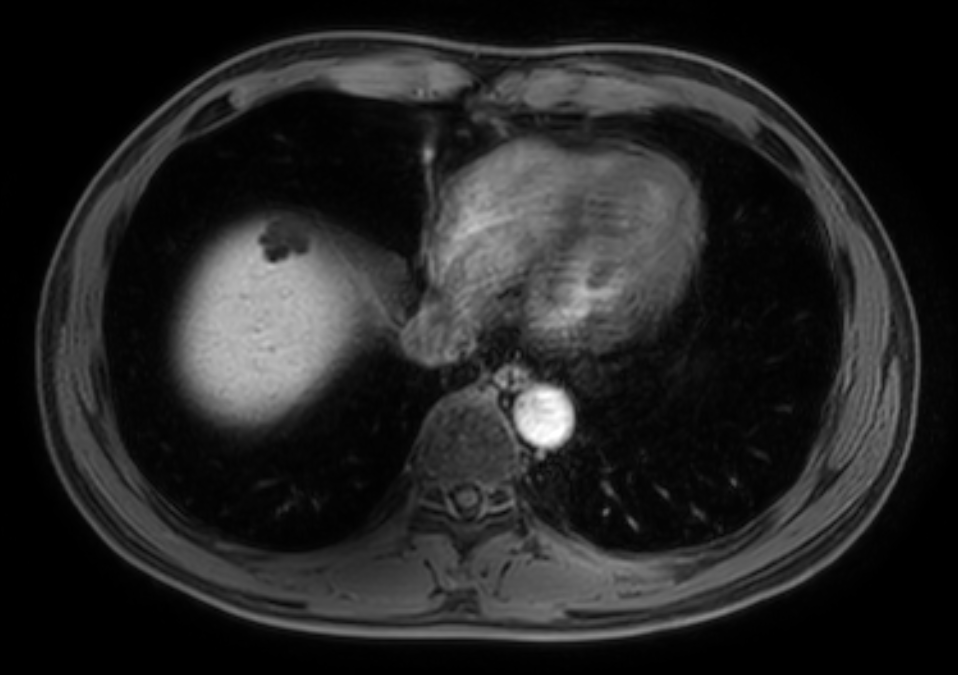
Preoperative liver MRI, hepatobiliary phase (gadoxetate): 9 axial slices through the liver, ordered from head to feet.
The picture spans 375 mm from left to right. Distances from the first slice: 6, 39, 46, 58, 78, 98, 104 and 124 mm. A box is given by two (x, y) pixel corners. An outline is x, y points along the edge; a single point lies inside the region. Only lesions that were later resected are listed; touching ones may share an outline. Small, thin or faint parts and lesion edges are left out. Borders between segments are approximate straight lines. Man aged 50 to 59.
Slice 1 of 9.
Seen here: segments 4, 7 and 8.
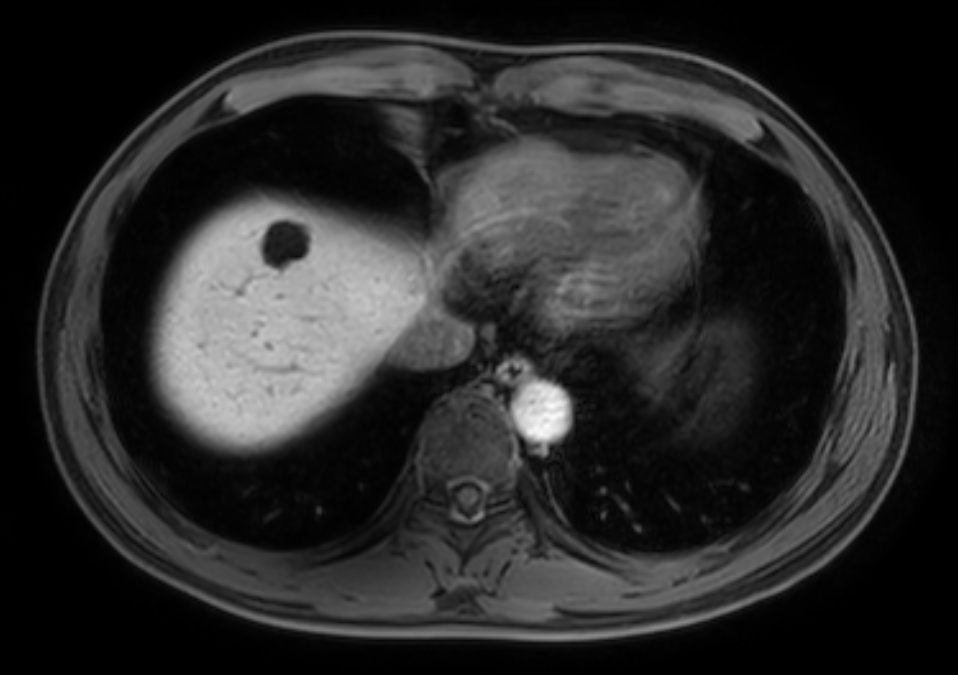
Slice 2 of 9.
Seen here: segments 2, 4, 7 and 8.
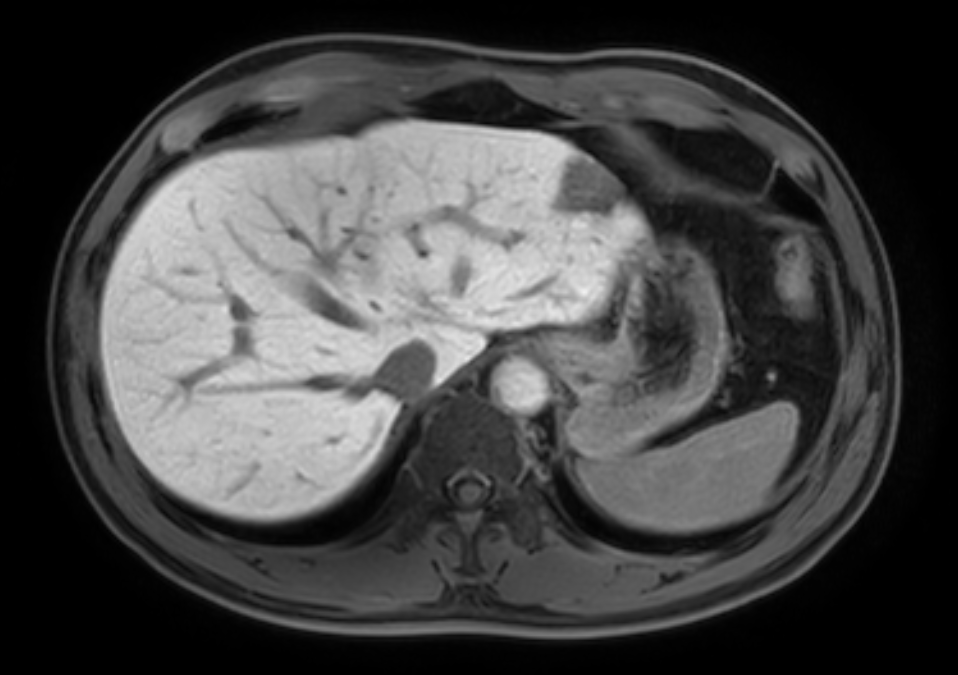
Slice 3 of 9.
Seen here: segments 1, 2, 4, 7 and 8. Hepatic lesion at (552, 158)-(622, 216), lying in segment 2, 29 mm across on this slice, hypointense to the surrounding liver.
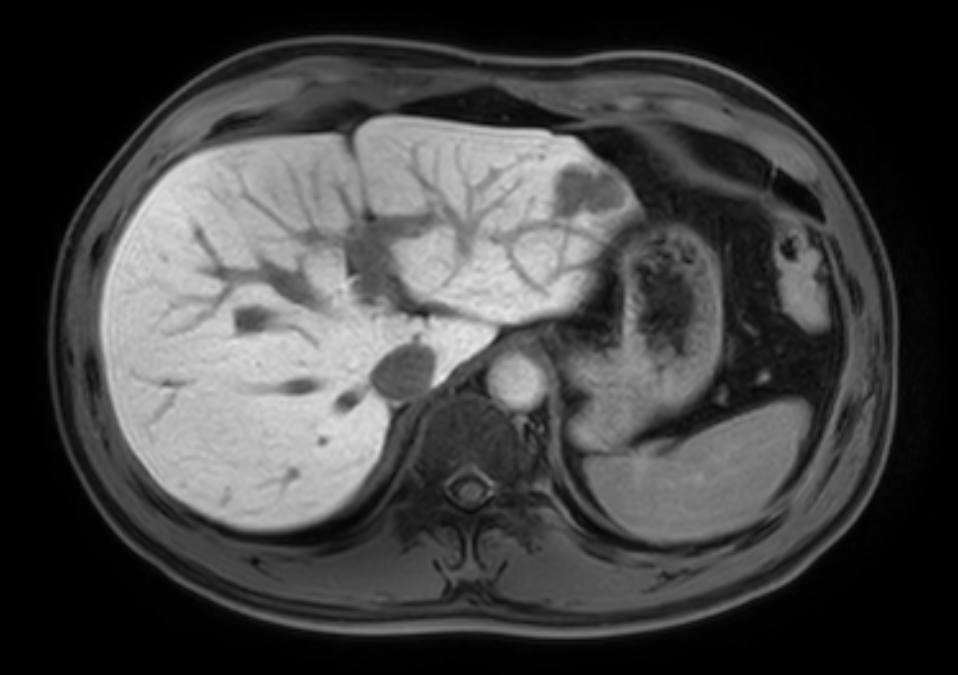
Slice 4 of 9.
Seen here: segments 1, 3, 4, 7 and 8. Hepatic lesion at (553, 163)-(626, 218), in segment 3, longest diameter 30 mm here, hypointense relative to the liver.
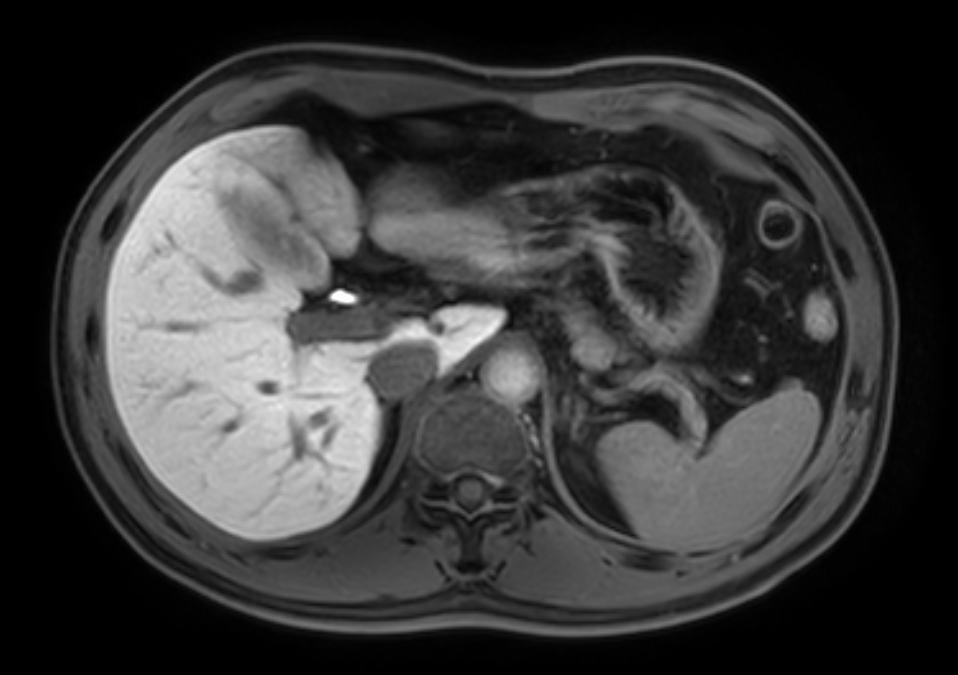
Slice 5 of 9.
Seen here: segments 1, 3, 4, 5 and 6.
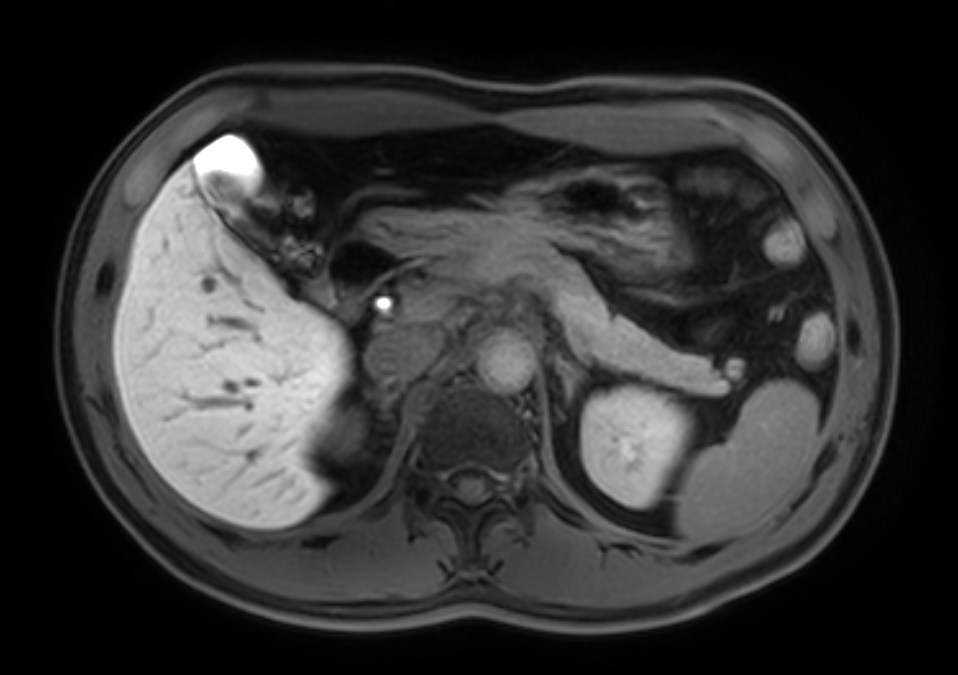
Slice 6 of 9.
Seen here: segments 5 and 6.
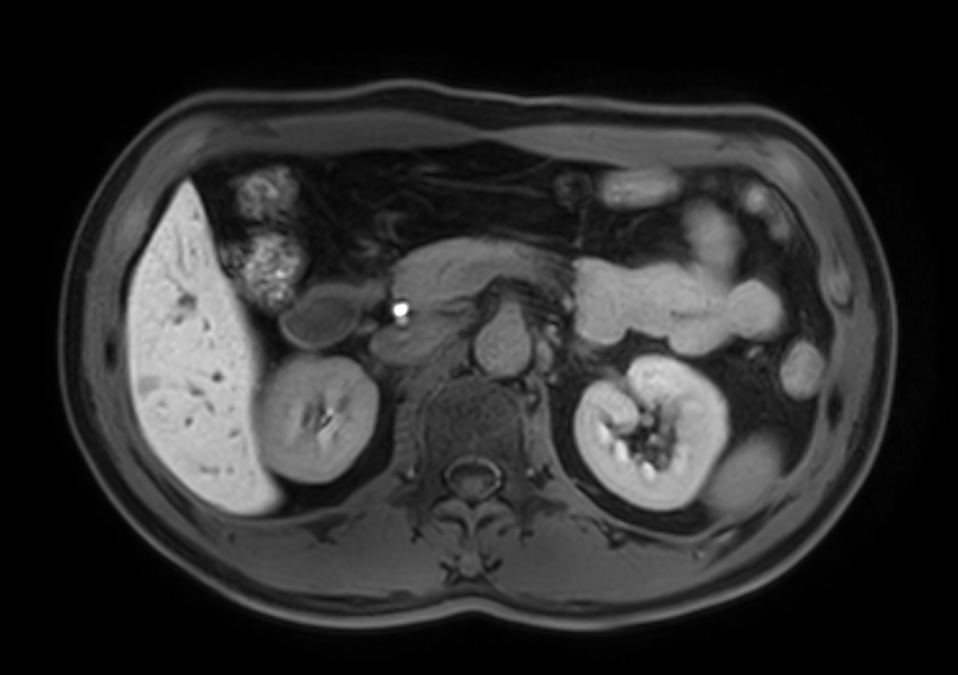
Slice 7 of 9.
Seen here: segments 5 and 6.
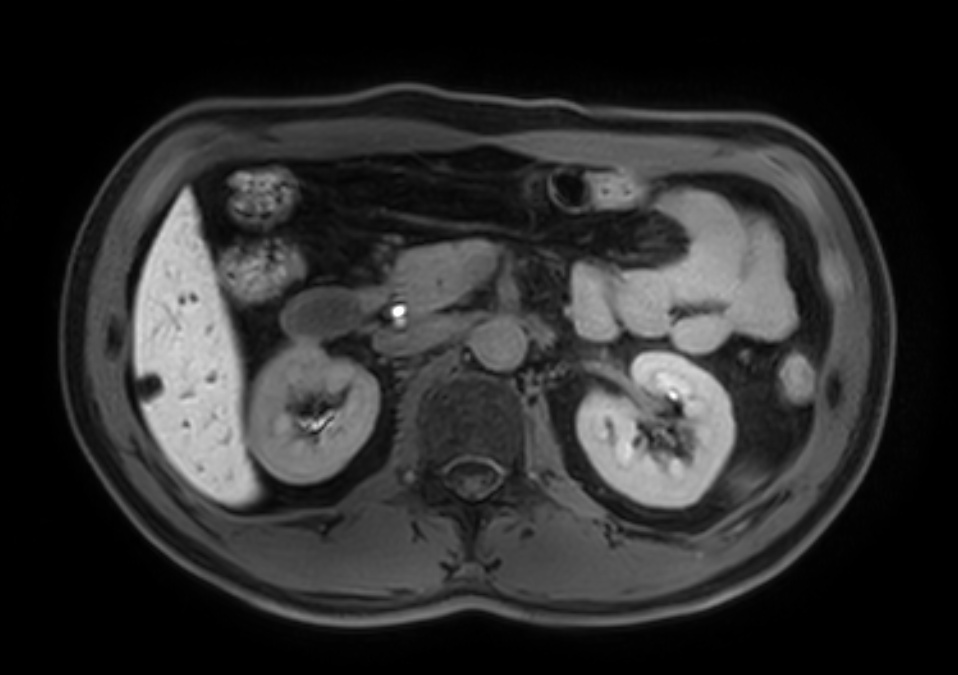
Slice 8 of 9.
Seen here: segments 5 and 6.
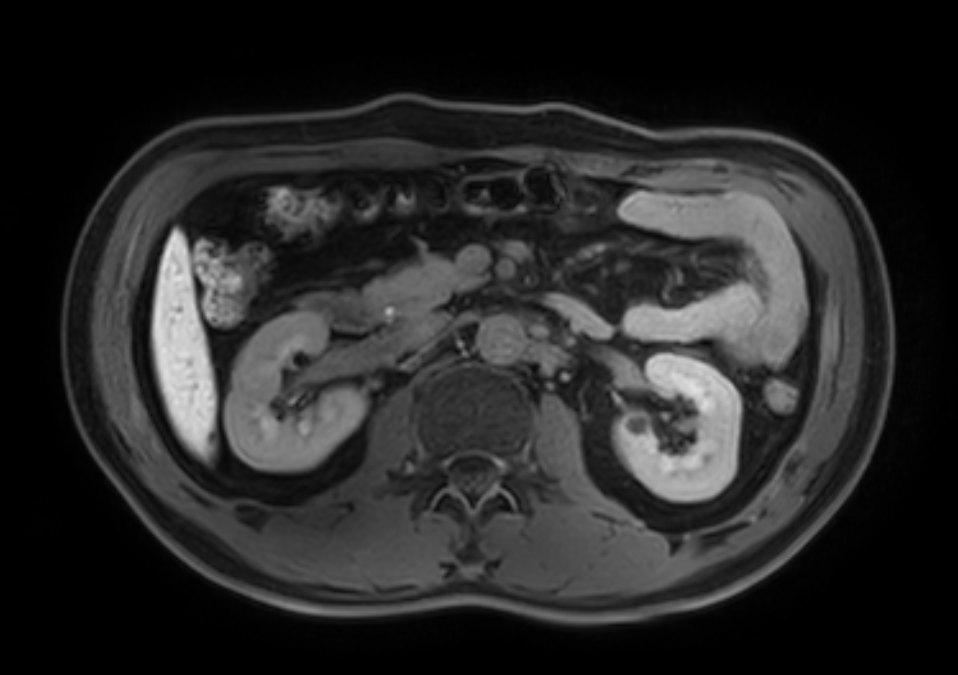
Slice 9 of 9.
Seen here: the liver.
Impression: hepatic lesion in segments 2 and 3, up to 30 mm across; later resected. Pathology result on record: hepatocellular carcinoma.